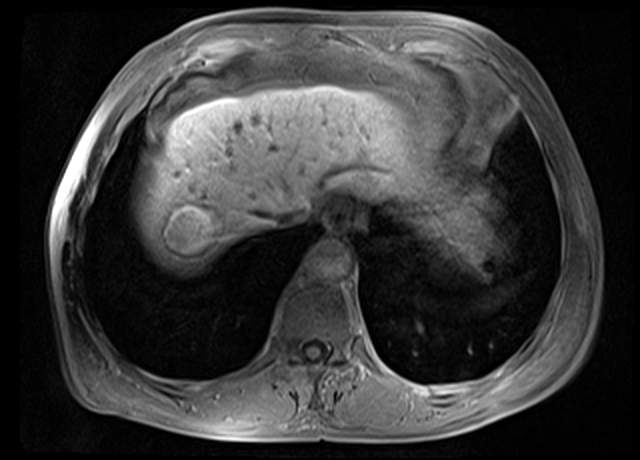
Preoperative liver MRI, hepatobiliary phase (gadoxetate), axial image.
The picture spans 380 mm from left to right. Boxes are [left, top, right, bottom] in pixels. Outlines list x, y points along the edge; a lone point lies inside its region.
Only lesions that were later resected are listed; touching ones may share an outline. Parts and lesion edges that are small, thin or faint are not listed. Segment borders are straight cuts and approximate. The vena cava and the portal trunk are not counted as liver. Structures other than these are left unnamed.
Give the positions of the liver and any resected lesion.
The liver occupies [138, 86, 493, 271]. The hepatic lesion lies at [164, 204, 225, 257], in segment VII, longest diameter 40 mm here.